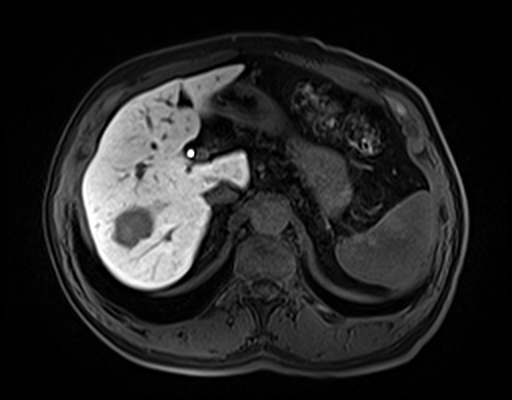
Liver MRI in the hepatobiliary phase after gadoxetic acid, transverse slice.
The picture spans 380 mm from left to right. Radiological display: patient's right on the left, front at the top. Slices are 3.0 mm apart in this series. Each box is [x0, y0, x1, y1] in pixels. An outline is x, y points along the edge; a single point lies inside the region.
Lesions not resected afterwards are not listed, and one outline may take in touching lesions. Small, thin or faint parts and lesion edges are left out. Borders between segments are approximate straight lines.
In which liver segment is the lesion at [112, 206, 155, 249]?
Segment VII.
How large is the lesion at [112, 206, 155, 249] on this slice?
About 35 mm.
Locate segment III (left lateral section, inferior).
Outline 234,64 243,66 241,71 223,87 216,89 207,98 207,109 198,113 194,109 192,98 182,87 182,82 186,78 222,66 233,66.
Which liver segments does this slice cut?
Segments I, III, IV, VII and VIII.
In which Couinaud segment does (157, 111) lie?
Segment IV (left medial section).
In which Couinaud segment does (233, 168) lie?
Segment I (caudate lobe).
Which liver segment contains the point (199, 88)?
Segment III (left lateral section, inferior).